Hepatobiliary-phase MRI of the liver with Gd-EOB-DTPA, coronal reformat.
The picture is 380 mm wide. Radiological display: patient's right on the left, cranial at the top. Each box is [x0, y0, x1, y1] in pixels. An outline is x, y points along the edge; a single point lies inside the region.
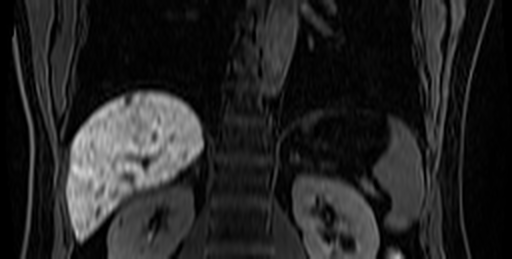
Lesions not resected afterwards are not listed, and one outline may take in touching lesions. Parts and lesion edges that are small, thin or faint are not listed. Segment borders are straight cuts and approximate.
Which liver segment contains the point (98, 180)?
Segment VI (right posterior section, inferior).
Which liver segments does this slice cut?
Segments VI and VII.
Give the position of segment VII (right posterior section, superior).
[72, 93, 203, 149].